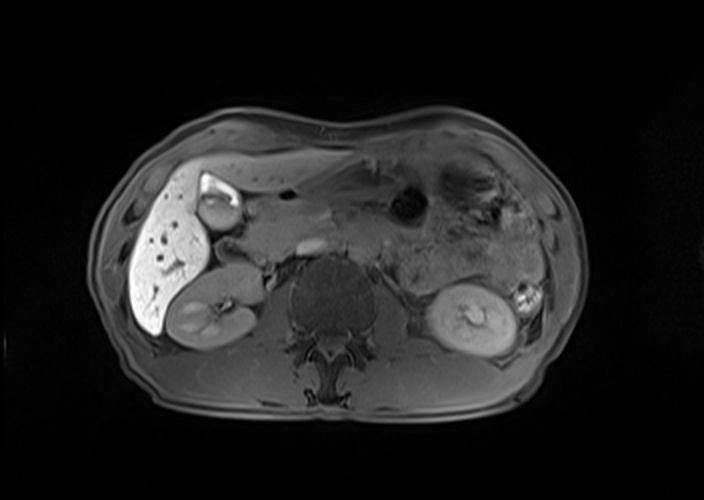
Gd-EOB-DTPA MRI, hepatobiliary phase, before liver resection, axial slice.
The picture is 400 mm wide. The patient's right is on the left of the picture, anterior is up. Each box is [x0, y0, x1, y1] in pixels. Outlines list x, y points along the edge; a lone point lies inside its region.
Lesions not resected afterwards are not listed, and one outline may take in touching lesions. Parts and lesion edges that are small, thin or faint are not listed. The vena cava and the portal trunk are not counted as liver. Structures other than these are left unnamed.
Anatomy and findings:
- Liver: outline 302,148 351,153 337,163 328,163 325,171 291,187 265,191 242,189 227,177 199,168 195,215 209,240 209,259 203,271 186,283 167,304 161,335 150,335 136,321 130,303 128,264 140,226 166,182 186,160 197,160 200,156 249,154 253,158
- Right paraspinal musculature: outline 244,352 277,352 287,354 292,362 297,360 298,364 319,366 319,387 303,392 303,407 284,407 277,401 226,403 180,385 166,367 172,356 233,358 234,354
- Left paraspinal musculature: outline 412,358 475,362 493,368 499,383 489,393 455,405 352,407 348,403 348,394 342,393 338,382 334,381 346,364 357,368 370,360 395,362
No resected lesion lies on this slice.